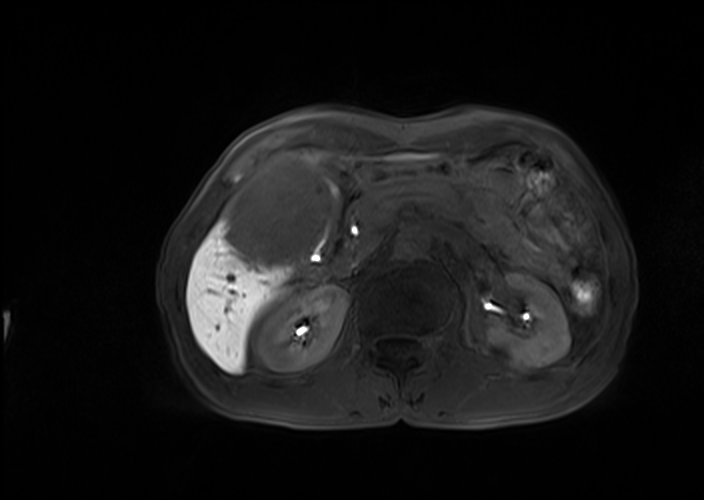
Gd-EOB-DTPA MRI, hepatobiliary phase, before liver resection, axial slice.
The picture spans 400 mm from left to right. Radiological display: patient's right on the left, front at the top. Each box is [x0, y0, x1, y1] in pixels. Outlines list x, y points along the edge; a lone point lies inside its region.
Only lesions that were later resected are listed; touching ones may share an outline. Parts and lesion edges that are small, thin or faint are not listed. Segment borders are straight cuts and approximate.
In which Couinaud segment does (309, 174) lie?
Segment IV.
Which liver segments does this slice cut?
Segments IV, V and VI.
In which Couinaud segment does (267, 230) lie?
Segment V.
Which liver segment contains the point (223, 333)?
Segment VI.
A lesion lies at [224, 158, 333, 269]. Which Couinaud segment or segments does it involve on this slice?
Segment V with extension into segment IV.